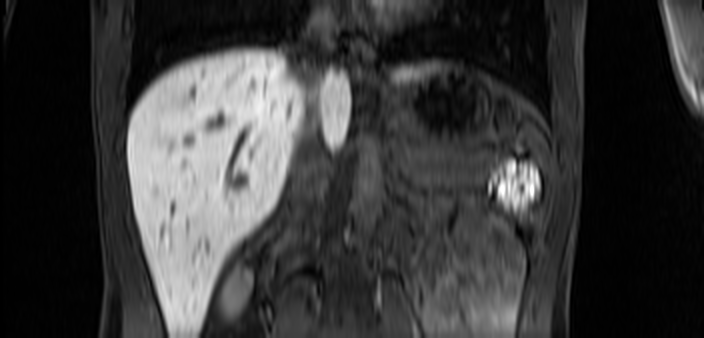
Hepatobiliary-phase MRI of the liver with Gd-EOB-DTPA, coronal reconstruction from the axial series.
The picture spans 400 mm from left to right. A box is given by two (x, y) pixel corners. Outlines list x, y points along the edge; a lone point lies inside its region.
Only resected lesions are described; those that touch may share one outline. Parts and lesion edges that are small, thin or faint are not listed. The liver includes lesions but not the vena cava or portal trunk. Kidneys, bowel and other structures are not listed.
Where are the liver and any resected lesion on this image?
The liver occupies outline (214, 48) (282, 53) (285, 72) (303, 75) (307, 88) (301, 98) (308, 111) (327, 69) (346, 74) (351, 120) (338, 152) (330, 151) (320, 131) (314, 136) (295, 133) (297, 146) (289, 154) (283, 188) (257, 230) (223, 260) (201, 331) (197, 337) (168, 337) (130, 194) (130, 112) (144, 85) (169, 63).
No lesion that was later resected is cut by this slice.